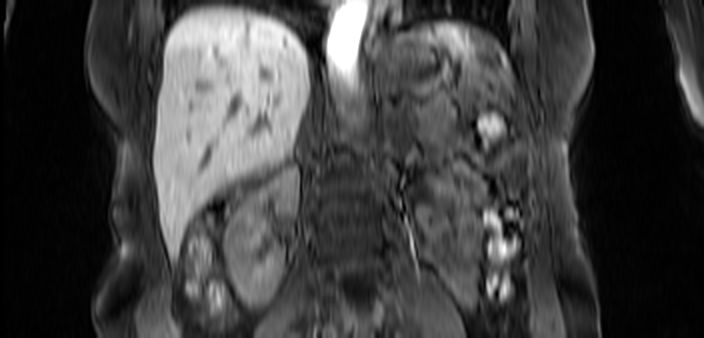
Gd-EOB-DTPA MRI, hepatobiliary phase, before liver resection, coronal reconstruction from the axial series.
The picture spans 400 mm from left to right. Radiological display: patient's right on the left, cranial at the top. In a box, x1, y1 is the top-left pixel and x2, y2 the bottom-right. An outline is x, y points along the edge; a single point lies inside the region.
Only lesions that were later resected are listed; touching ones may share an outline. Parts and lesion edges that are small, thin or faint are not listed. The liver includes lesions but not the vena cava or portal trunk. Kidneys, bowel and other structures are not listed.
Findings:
- Liver: outline 205,5 236,5 239,11 259,11 267,21 280,21 286,26 297,38 307,59 309,93 291,151 285,152 278,163 267,163 250,179 221,184 187,223 179,257 171,258 162,236 158,180 154,178 156,117 164,72 164,48 180,17 186,11 202,11